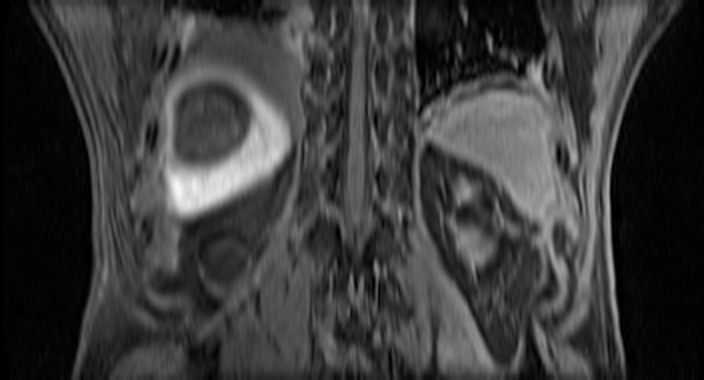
Preoperative liver MRI, hepatobiliary phase (gadoxetate), coronal reformatted image.
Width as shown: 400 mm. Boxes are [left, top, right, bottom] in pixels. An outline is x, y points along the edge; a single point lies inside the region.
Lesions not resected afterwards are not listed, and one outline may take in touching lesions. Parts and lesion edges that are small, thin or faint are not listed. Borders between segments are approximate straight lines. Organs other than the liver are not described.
Segment VI: [160, 153, 279, 210]. Segment VII lies at [160, 58, 287, 152]. The lesion is seen at [168, 69, 257, 168], in segment VII with extension into segment VI, longest diameter 61 mm here, darker than the surrounding parenchyma.